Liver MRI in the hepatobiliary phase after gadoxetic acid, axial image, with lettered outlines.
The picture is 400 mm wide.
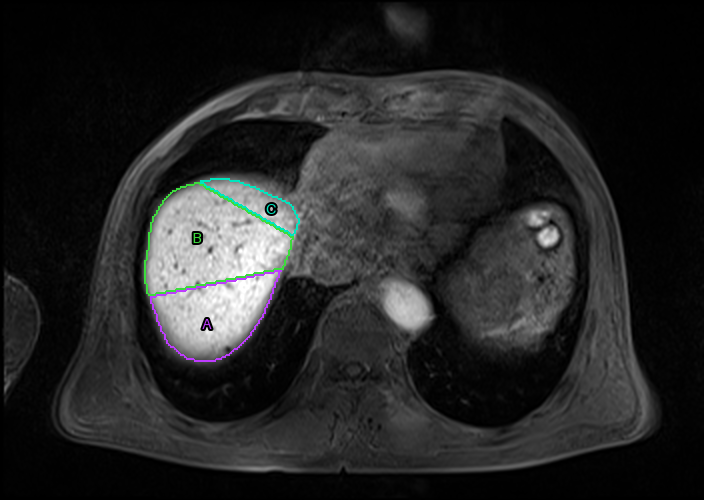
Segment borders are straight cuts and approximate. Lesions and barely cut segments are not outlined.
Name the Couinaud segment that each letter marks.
A: segment 7
B: segment 8
C: segment 4